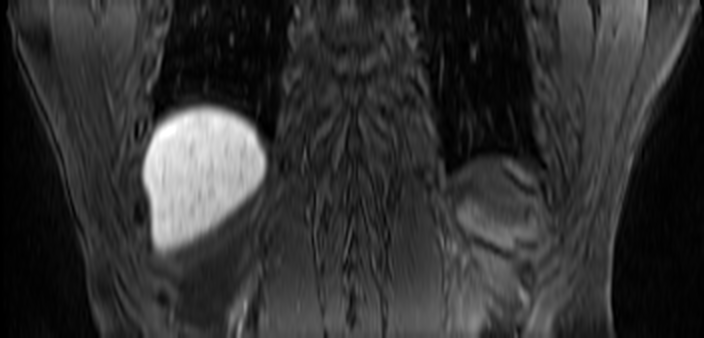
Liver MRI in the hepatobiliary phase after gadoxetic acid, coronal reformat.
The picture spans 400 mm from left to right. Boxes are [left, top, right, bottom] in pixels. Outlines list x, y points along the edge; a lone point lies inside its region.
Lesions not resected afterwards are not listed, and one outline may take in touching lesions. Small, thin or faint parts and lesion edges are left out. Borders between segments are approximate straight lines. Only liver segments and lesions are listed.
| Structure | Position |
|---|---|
| segment VI | outline 144,169 263,169 263,172 251,194 227,212 227,220 222,226 209,231 206,237 193,237 175,252 154,252 152,202 144,183 |
| segment VII | outline 197,106 214,106 217,111 228,111 231,116 240,116 246,121 253,128 265,167 144,168 146,154 158,128 171,116 178,116 181,111 194,111 |